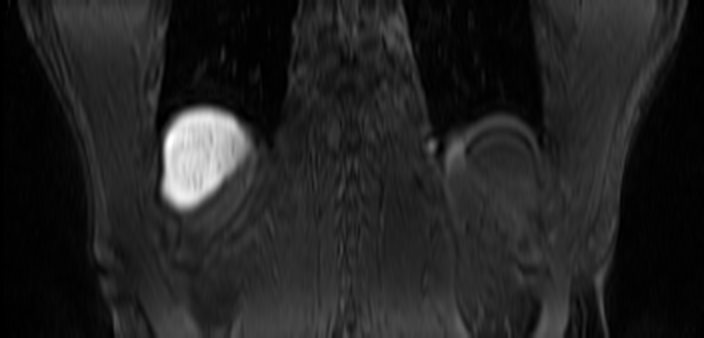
Gadoxetic acid (Gd-EOB-DTPA) enhanced liver MRI, hepatobiliary phase, coronal reformatted image.
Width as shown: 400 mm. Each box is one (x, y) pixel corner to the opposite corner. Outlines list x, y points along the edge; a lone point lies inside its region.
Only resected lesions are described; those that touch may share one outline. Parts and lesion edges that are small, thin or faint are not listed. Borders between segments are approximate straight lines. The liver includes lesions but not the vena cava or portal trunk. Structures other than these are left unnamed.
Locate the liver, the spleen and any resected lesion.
The liver occupies outline 183,111 224,111 227,116 234,116 251,138 251,151 239,167 213,194 190,210 167,200 162,188 166,172 162,143 166,141 170,122 177,121. Spleen: outline 493,153 504,153 506,158 513,159 519,175 513,183 530,185 531,194 526,194 525,190 523,194 516,194 514,189 508,188 510,180 501,179 494,172.